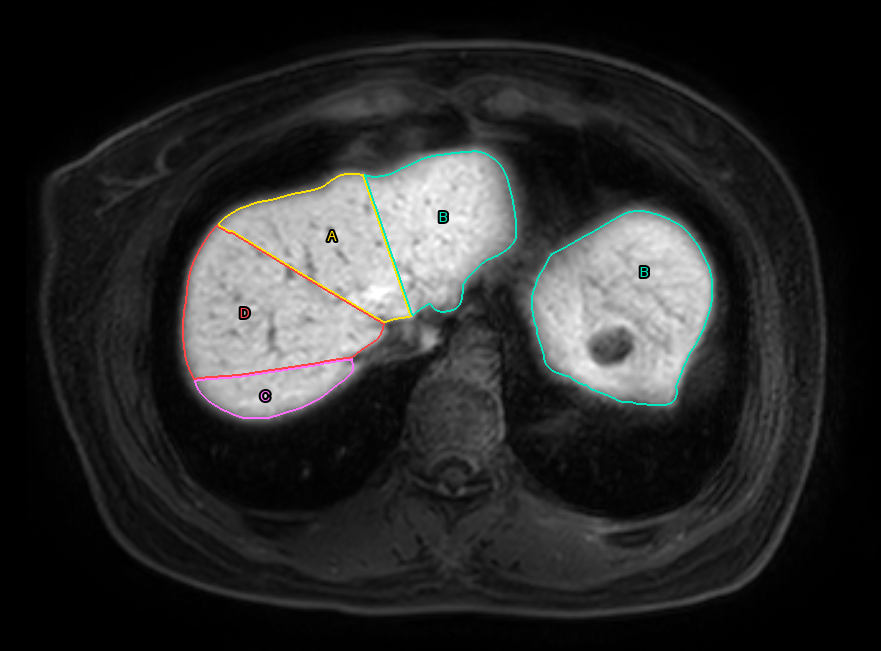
Hepatobiliary-phase MRI of the liver with Gd-EOB-DTPA, axial image, with regions outlined and lettered.
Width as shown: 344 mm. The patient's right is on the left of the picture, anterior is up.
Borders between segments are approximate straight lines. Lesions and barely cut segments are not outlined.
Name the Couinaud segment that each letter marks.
A: S4
B: S2
C: S7
D: S8